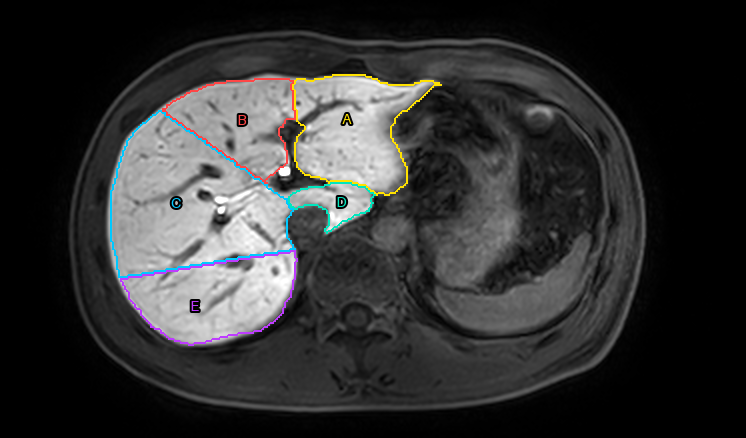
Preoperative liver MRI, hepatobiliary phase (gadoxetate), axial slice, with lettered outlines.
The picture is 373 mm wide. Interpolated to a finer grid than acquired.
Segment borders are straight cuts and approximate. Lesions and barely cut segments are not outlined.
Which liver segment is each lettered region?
A: Couinaud segment III
B: Couinaud segment IV
C: Couinaud segment V
D: Couinaud segment I
E: Couinaud segment VI